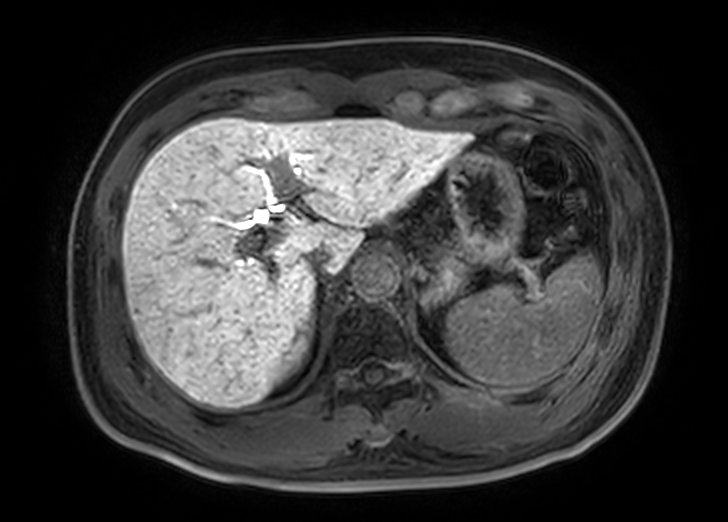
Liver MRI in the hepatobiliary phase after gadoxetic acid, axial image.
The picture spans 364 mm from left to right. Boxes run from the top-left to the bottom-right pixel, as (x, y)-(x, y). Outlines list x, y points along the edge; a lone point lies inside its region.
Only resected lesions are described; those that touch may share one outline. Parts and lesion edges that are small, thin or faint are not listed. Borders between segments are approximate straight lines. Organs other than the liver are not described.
Findings:
- S1: outline (302, 220) (327, 220) (357, 228) (363, 232) (363, 239) (341, 269) (330, 271) (330, 254) (325, 249) (302, 251) (298, 247) (294, 228)
- S3: (274, 120)-(467, 229)
- S4: outline (222, 118) (273, 124) (281, 153) (257, 164) (267, 186) (257, 201) (170, 145) (186, 130)
- S5: outline (168, 144) (253, 202) (229, 216) (233, 253) (239, 263) (126, 275) (122, 242) (132, 190) (146, 164) and outline (292, 234) (295, 238) (297, 247) (303, 252) (301, 257) (276, 259) (274, 257) (276, 248) (282, 242) (285, 242) (286, 238)
- S6: (126, 258)-(313, 407)
No resected lesion lies on this slice.